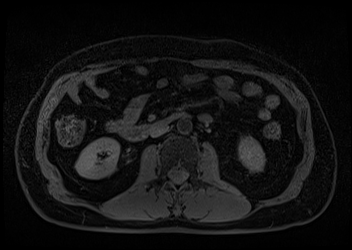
Liver MRI in the hepatobiliary phase after gadoxetic acid, axial image.
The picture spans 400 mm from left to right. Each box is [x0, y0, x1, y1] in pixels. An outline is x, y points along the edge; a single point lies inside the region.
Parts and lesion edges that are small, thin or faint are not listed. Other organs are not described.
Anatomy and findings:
- Right paraspinal muscle group (erector spinae): [103, 187, 172, 219]
- Left paraspinal muscle group (erector spinae): [182, 188, 249, 219]